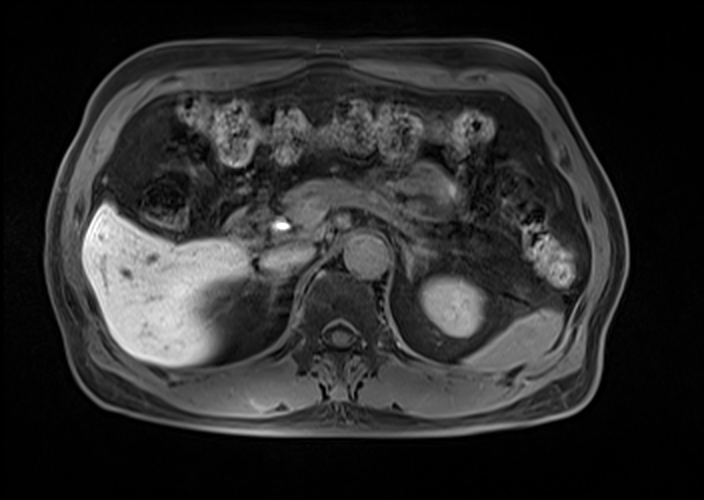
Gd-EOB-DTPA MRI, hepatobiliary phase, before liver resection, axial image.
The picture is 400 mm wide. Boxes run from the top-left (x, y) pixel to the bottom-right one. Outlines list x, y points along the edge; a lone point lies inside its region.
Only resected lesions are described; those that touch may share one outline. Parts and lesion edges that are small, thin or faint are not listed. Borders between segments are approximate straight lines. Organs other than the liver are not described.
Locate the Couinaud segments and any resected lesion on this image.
Segment V (right anterior section, inferior) occupies (82, 202) to (249, 305). Segment VI (right posterior section, inferior) occupies (100, 292) to (219, 367).
No lesion that was later resected is cut by this slice.